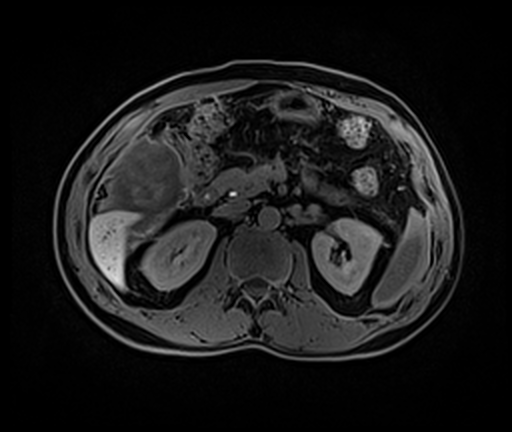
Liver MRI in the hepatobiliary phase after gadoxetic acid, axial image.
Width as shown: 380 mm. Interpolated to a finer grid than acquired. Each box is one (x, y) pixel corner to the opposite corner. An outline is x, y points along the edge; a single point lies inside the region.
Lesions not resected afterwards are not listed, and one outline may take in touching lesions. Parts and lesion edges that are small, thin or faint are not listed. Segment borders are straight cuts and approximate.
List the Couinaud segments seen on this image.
Segments V and VI.
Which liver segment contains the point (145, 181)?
Segment V (right anterior section, inferior).
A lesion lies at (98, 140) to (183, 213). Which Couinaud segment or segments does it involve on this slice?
Segment V.
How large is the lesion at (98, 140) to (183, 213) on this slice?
About 70 mm.
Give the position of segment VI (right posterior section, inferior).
Outline 90,234 149,234 123,256 123,281 127,288 125,293 114,287 94,263 90,255.
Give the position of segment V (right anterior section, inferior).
(90, 140) to (185, 233).
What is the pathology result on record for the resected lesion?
Hepatocellular carcinoma.